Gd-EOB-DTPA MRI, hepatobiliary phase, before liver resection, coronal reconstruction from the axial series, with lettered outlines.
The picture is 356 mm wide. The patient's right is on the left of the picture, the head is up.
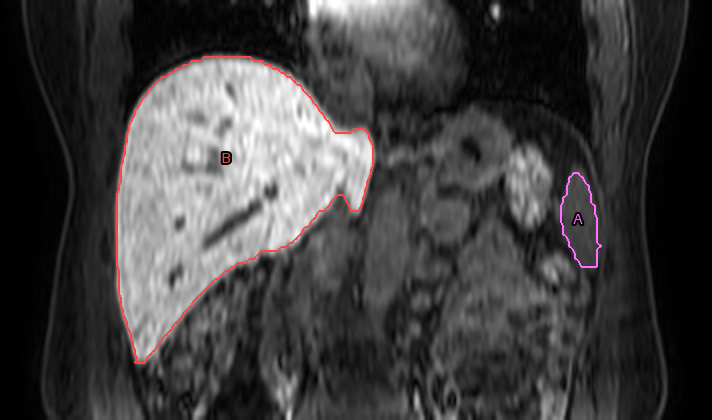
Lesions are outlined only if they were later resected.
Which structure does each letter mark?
A: spleen
B: liver